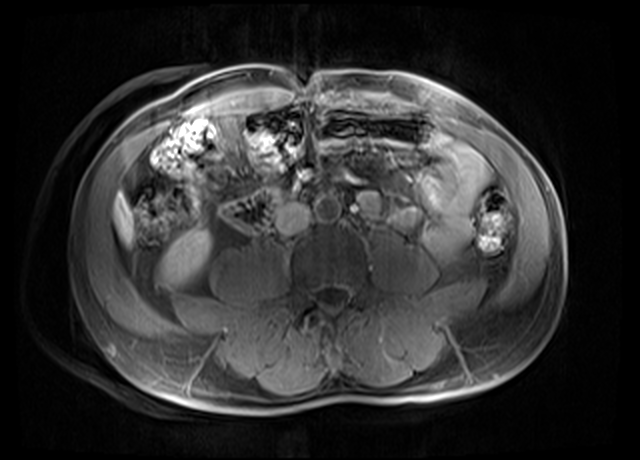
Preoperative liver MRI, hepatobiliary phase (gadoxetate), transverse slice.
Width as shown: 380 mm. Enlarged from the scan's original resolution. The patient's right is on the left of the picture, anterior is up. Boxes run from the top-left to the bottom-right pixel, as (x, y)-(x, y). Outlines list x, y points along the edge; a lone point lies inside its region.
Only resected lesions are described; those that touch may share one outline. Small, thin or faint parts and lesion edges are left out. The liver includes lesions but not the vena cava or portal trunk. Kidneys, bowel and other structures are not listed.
Liver: (123, 221). The right paraspinal musculature occupies (220, 322)-(321, 393). The left paraspinal musculature is seen at (342, 322)-(443, 383).
This slice passes through no resected lesion.